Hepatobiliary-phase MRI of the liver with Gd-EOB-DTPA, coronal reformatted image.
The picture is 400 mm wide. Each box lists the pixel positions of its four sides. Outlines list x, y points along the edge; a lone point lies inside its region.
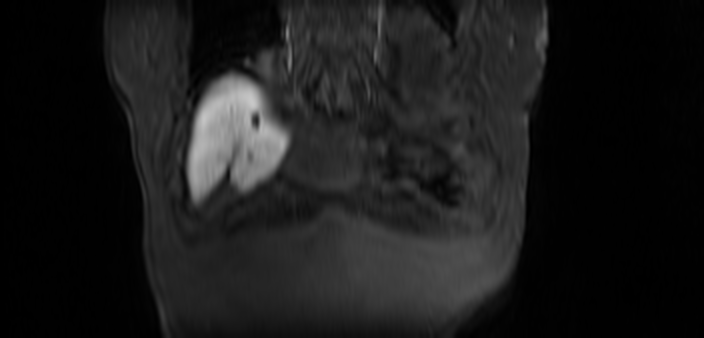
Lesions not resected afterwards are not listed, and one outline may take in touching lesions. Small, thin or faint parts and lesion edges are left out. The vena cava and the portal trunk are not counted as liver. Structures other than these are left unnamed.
Anatomy and findings:
- Liver: outline (219, 79) (254, 79) (257, 85) (263, 85) (273, 109) (263, 110) (261, 114) (281, 122) (289, 146) (279, 167) (249, 194) (238, 194) (230, 183) (230, 164) (209, 194) (203, 196) (205, 204) (199, 205) (188, 188) (190, 170) (186, 159) (192, 146) (196, 112)